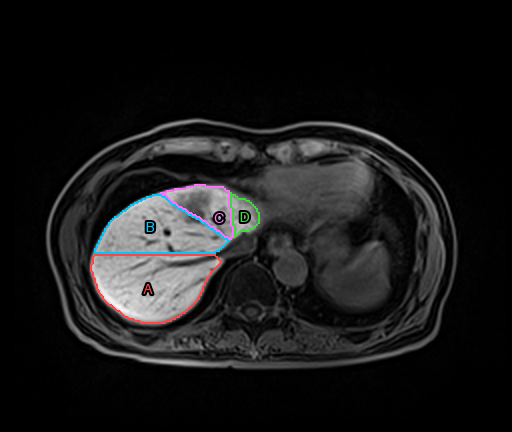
Preoperative liver MRI, hepatobiliary phase (gadoxetate), axial slice, with lettered outlines.
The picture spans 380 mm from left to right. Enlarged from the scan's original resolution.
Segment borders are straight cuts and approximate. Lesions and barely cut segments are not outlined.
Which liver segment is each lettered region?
A: segment VII (right posterior section, superior)
B: segment VIII (right anterior section, superior)
C: segment IV (left medial section)
D: segment II (left lateral section, superior)